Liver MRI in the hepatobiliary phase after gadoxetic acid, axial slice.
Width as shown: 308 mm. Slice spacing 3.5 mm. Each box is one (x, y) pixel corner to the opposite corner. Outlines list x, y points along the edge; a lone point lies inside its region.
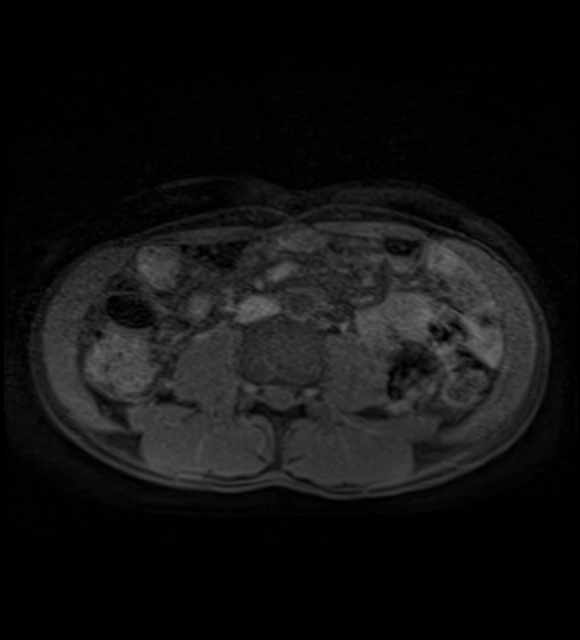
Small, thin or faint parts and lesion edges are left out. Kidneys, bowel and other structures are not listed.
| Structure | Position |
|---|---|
| right paraspinal musculature | (142, 416) to (269, 473) |
| left paraspinal musculature | (286, 424) to (411, 485) |